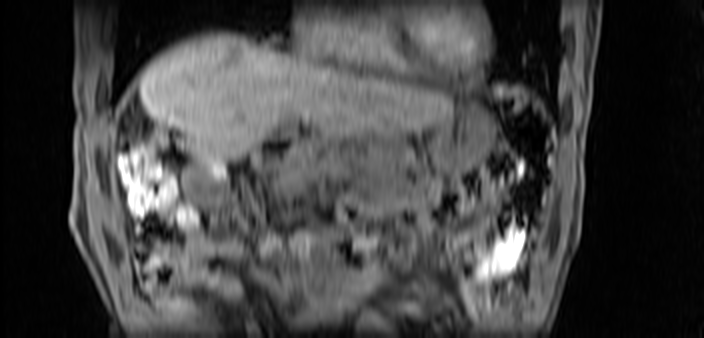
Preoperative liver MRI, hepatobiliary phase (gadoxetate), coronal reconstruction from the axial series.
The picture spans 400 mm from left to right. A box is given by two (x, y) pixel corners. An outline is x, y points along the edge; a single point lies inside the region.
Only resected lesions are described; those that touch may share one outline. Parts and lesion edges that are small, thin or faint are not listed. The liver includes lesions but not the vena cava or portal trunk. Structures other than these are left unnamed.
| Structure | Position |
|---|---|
| liver | outline (203, 32) (274, 53) (309, 74) (446, 95) (453, 114) (418, 131) (323, 131) (307, 120) (304, 126) (265, 131) (237, 157) (192, 157) (180, 133) (161, 126) (160, 117) (146, 109) (140, 91) (147, 63) |